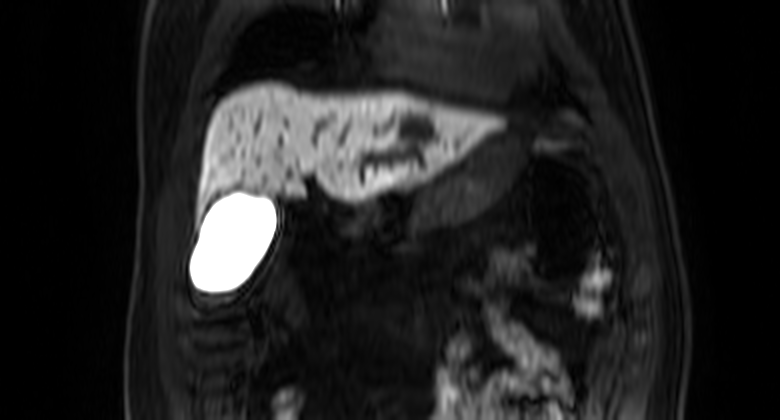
Liver MRI in the hepatobiliary phase after gadoxetic acid, coronal reformat.
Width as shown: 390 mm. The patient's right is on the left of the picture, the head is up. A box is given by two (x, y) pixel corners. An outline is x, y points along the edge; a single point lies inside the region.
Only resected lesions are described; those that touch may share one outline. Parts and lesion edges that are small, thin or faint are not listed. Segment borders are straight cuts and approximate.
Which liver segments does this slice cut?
Segments II, III and IV.
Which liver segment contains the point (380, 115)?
Segment II (left lateral section, superior).
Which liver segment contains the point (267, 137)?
Segment IV (left medial section).
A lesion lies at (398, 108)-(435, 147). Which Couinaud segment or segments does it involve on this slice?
Segment II.
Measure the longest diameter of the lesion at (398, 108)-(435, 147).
About 21 mm.
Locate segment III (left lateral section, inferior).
Outline (320, 140) (477, 142) (469, 149) (470, 155) (450, 167) (437, 167) (435, 178) (425, 179) (420, 187) (387, 187) (372, 199) (331, 199) (322, 194) (316, 182).
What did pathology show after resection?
Primary intrahepatic bile duct lymphoepithelioma-like carcinoma.